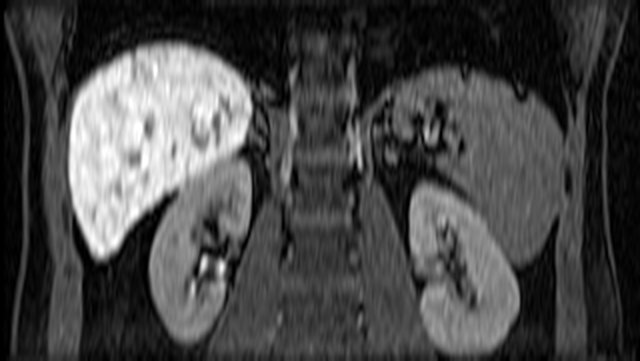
Preoperative liver MRI, hepatobiliary phase (gadoxetate), coronal reformat.
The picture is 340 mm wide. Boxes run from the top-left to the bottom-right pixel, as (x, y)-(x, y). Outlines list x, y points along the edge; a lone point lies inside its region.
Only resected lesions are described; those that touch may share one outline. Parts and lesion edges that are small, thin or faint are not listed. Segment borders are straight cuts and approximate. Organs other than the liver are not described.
Findings:
- Segment 6: outline (71, 129) (245, 130) (245, 133) (241, 145) (230, 157) (211, 163) (200, 174) (191, 174) (170, 191) (163, 191) (123, 232) (119, 246) (98, 258) (86, 241) (74, 207) (70, 184)
- Segment 7: (72, 45)-(251, 129)
No resected lesion lies on this slice.